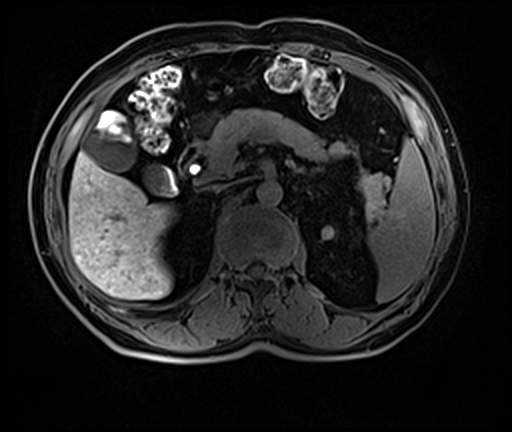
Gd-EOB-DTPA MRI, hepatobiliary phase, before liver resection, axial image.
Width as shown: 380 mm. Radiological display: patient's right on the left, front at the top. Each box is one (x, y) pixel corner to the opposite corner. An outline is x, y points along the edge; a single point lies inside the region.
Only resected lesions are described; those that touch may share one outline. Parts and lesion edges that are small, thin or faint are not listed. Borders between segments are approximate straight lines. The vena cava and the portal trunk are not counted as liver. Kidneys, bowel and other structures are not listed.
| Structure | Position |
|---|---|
| liver | (68, 152) to (171, 299) |
| spleen | (370, 140) to (433, 303) |
| right back muscle group (paraspinal) | outline 226,284 238,292 245,292 251,302 251,313 235,335 216,339 211,345 166,345 146,331 144,322 152,320 179,320 185,326 194,306 |
| left back muscle group (paraspinal) | (262, 284) to (367, 345) |